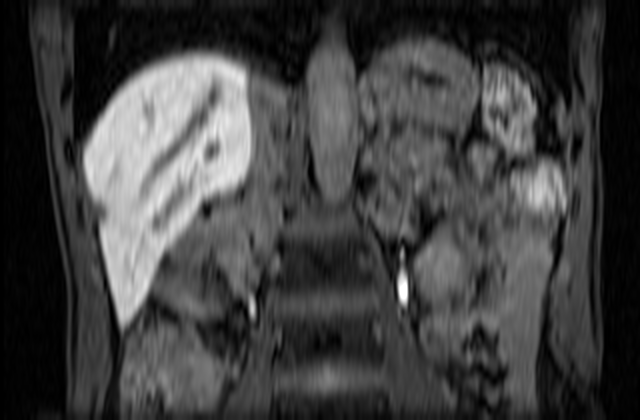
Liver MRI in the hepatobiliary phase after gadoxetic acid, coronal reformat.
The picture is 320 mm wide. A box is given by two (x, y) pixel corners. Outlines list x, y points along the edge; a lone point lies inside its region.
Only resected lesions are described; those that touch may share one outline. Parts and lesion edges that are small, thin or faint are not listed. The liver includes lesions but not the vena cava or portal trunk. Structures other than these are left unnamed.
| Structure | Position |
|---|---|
| liver | outline (171, 56) (224, 56) (227, 63) (245, 71) (251, 127) (247, 180) (238, 188) (221, 188) (218, 195) (201, 197) (199, 215) (189, 218) (182, 237) (173, 237) (165, 246) (133, 320) (121, 328) (102, 225) (96, 222) (98, 211) (86, 173) (86, 148) (116, 92) (141, 70) (168, 63) |
| focal liver lesion | outline (95, 196) (103, 197) (103, 201) (109, 218) (108, 223) (97, 223) (96, 222) (98, 211) (94, 208) (94, 197); 15 mm across on this slice; hypointense to the surrounding liver |